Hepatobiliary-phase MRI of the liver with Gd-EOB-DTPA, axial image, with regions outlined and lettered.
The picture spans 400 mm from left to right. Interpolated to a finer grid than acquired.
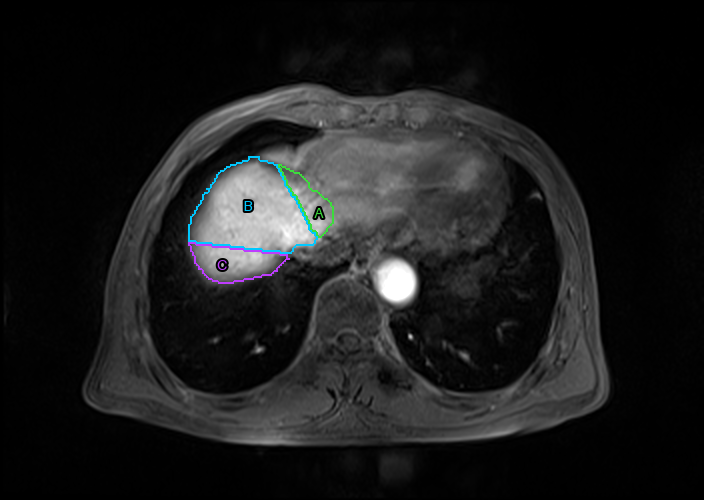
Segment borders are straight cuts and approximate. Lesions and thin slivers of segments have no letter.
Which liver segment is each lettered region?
A: segment IV
B: segment VIII
C: segment VII